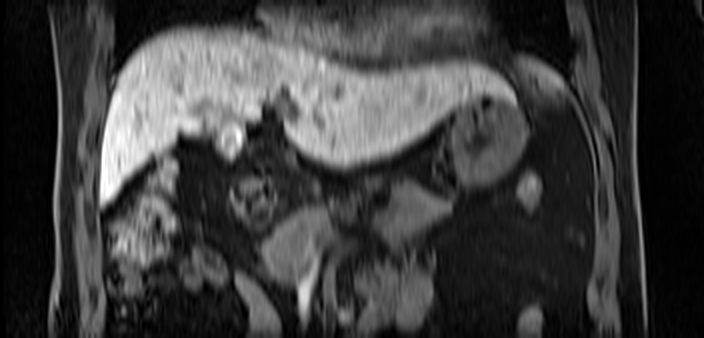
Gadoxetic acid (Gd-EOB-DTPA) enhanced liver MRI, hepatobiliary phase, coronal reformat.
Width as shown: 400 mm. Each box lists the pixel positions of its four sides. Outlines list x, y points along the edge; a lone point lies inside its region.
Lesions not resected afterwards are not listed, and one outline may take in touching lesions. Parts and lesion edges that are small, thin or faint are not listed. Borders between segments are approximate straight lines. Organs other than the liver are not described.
{"segment II": "left=296, top=58, right=517, bottom=116", "segment III": "left=284, top=116, right=443, bottom=168", "segment IV": "outline (246, 32) (292, 42) (295, 48) (307, 48) (309, 53) (321, 59) (307, 98) (300, 105) (267, 105) (259, 112) (259, 120) (244, 120) (240, 110) (226, 104) (230, 91) (237, 84) (243, 84) (246, 77)", "segment V": "outline (108, 116) (196, 116) (203, 130) (181, 131) (172, 147) (166, 152) (153, 152) (142, 168) (127, 175) (113, 199) (101, 205) (98, 180)", "segment VIII": "left=108, top=26, right=245, bottom=115"}
No lesion that was later resected is cut by this slice.